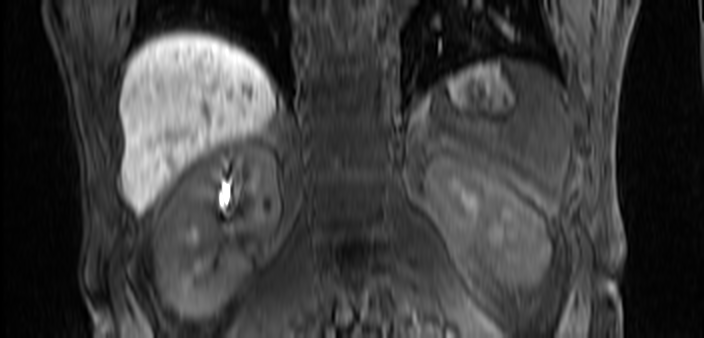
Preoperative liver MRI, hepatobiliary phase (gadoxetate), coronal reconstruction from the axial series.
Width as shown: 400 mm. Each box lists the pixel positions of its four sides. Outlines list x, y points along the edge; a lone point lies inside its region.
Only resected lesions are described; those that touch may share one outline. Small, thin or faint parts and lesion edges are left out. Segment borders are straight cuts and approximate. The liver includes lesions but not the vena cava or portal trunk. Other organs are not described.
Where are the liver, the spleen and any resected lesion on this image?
The liver lies at outline (171, 32) (200, 32) (203, 37) (228, 42) (231, 48) (241, 48) (259, 64) (269, 80) (273, 109) (269, 120) (254, 136) (239, 136) (236, 142) (222, 142) (220, 147) (211, 147) (208, 152) (193, 157) (157, 191) (154, 200) (137, 210) (124, 194) (122, 183) (126, 151) (120, 114) (122, 85) (140, 48) (157, 37) (168, 37). Spleen: outline (509, 69) (528, 69) (527, 77) (550, 90) (567, 117) (567, 167) (556, 200) (543, 200) (528, 175) (487, 142) (473, 142) (446, 120) (434, 120) (432, 101) (444, 95) (456, 121) (508, 127) (518, 98).